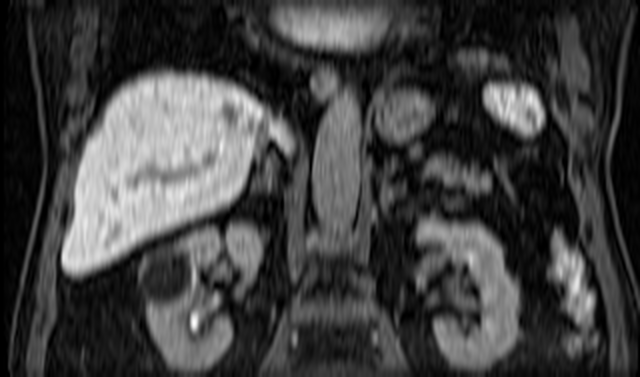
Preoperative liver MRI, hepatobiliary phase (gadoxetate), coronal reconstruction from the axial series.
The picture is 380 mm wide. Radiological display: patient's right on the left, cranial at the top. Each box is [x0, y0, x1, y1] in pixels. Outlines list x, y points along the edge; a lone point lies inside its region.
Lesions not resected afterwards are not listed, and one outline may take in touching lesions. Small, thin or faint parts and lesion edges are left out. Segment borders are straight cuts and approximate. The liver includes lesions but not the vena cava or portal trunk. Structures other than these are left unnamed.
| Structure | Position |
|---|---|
| liver | outline 135,77 208,77 211,82 234,82 262,106 249,154 249,175 228,211 209,211 196,223 185,223 168,235 151,235 106,270 65,276 60,254 74,222 76,184 88,136 100,128 102,107 116,89 124,88 and outline 281,118 283,119 283,122 287,125 289,134 291,136 291,139 293,142 293,151 292,152 283,152 282,148 278,145 278,142 274,139 274,136 272,134 268,134 268,125 269,124 278,124 280,122 |
This slice passes through no resected lesion.